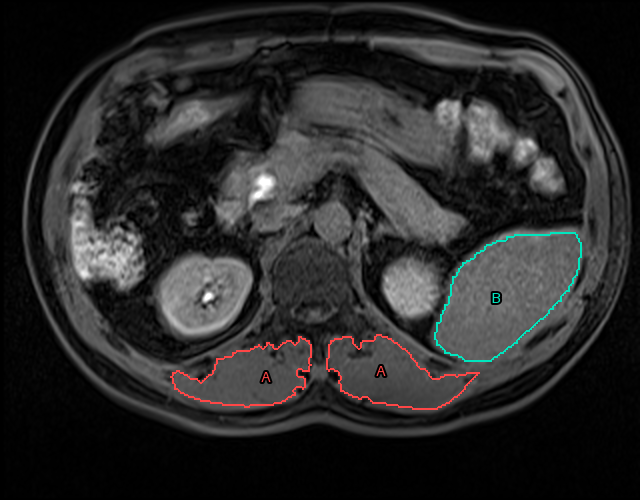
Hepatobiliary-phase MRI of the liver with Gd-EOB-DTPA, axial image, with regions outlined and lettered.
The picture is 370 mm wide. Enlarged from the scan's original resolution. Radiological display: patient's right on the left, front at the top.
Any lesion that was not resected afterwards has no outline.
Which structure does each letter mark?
A: paraspinal muscle group
B: spleen